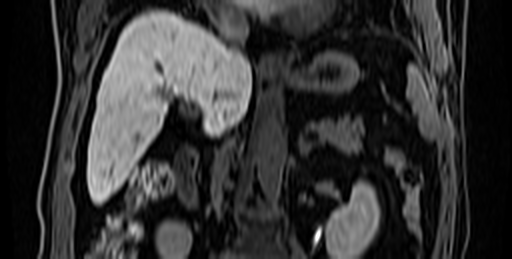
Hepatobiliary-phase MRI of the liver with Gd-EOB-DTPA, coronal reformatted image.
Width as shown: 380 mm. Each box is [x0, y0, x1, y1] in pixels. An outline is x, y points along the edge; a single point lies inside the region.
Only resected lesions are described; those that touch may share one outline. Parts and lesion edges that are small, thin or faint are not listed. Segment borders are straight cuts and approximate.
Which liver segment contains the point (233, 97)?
Segment I.
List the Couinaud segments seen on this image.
Segments I, V and VIII.
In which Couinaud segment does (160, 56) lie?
Segment VIII.
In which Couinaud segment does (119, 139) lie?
Segment V.